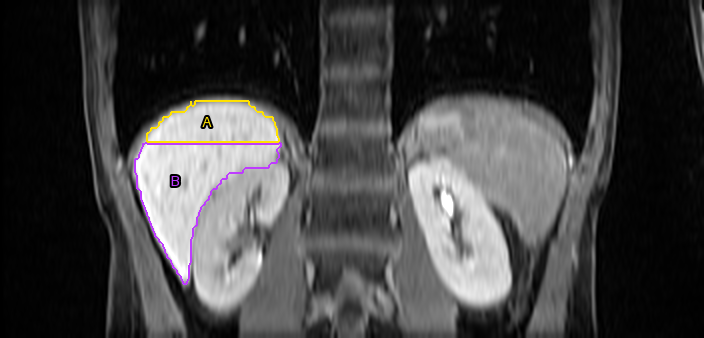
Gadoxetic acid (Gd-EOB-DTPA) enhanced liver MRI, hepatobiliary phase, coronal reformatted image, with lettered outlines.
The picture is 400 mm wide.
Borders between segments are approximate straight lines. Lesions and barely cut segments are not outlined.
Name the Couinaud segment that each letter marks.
A: segment VII
B: segment VI